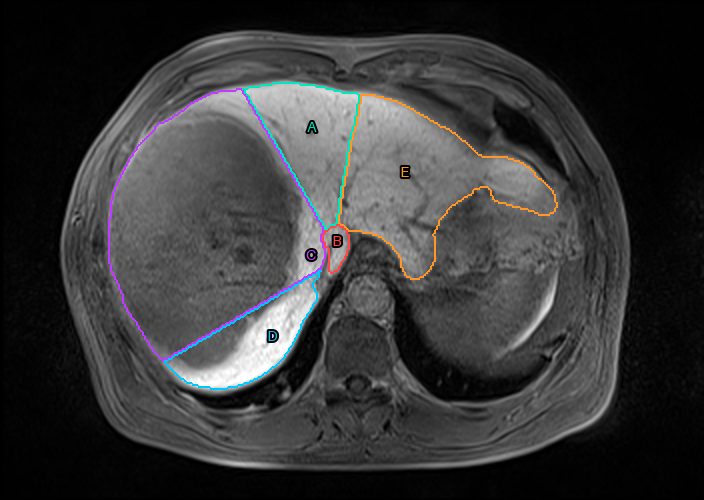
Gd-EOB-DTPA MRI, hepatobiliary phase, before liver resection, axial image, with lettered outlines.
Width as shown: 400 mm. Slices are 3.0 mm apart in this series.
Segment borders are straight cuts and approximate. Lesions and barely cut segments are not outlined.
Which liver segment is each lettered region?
A: segment IV
B: segment I
C: segment VIII
D: segment VII
E: segment II